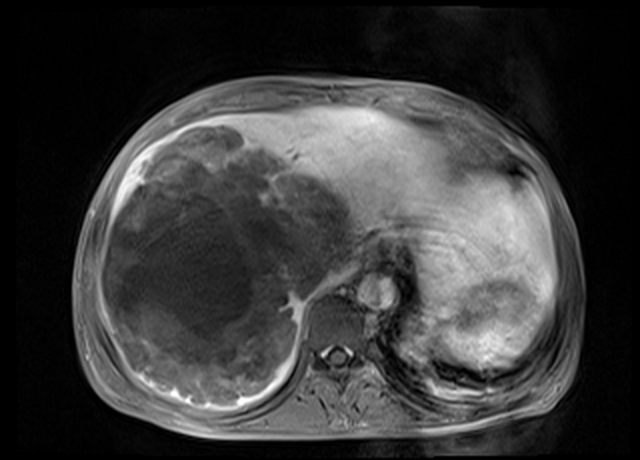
Gd-EOB-DTPA MRI, hepatobiliary phase, before liver resection, axial slice.
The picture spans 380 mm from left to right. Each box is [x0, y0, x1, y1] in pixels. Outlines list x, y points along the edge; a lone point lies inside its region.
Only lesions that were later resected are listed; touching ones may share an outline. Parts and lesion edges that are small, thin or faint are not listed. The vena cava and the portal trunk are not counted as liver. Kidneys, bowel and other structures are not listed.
Findings:
- Liver: outline 304,102 385,110 433,132 454,170 501,172 535,186 553,222 559,285 545,325 511,363 470,363 448,347 442,320 418,291 416,216 375,207 355,261 309,298 295,349 261,395 223,409 192,407 148,387 118,359 102,317 100,240 116,186 140,150 202,120
- Liver lesion: outline 194,124 229,124 327,182 347,200 357,228 347,269 330,271 303,301 289,294 297,335 273,385 231,407 194,405 134,375 100,301 100,256 124,178 154,142; measuring 170 mm on this slice; hypointense to the surrounding liver